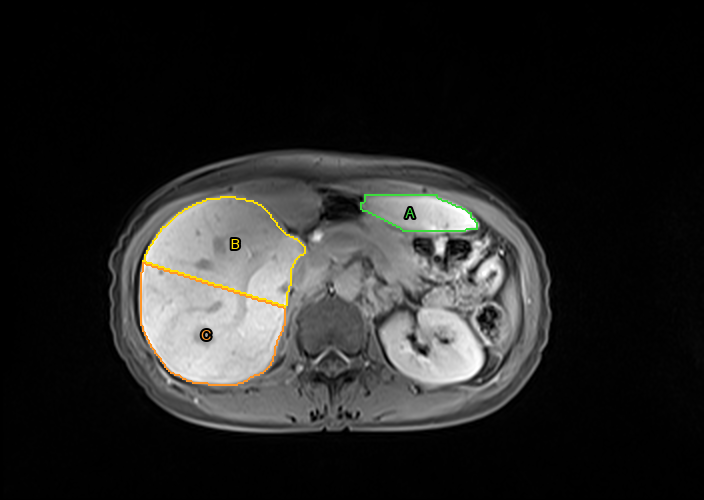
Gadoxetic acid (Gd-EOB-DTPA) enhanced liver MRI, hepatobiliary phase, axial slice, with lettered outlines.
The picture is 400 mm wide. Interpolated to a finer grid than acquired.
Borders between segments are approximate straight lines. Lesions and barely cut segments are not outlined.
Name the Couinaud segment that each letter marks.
A: Couinaud segment III
B: Couinaud segment V
C: Couinaud segment VI